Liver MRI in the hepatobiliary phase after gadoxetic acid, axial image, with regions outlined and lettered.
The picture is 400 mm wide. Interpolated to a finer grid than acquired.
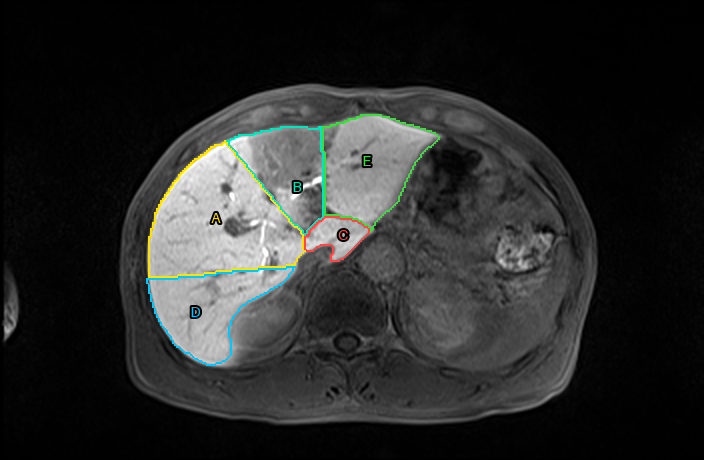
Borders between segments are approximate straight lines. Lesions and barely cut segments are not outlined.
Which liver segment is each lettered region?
A: segment 8
B: segment 4
C: segment 1
D: segment 7
E: segment 2